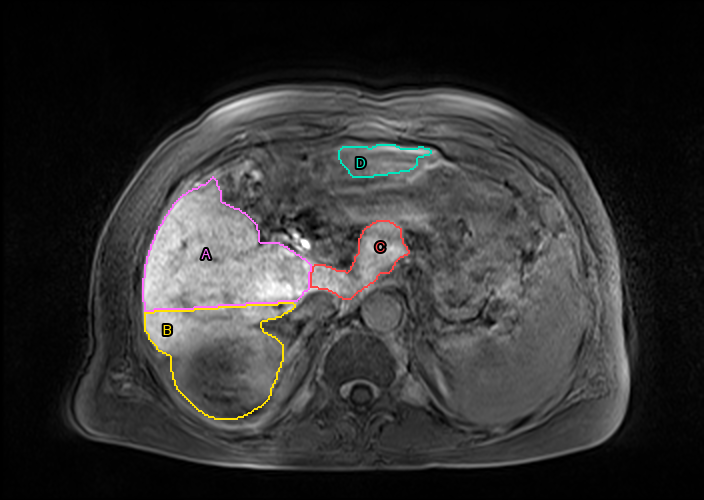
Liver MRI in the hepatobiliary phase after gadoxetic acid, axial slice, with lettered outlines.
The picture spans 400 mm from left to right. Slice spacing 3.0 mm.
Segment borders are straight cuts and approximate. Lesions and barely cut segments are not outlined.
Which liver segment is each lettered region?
A: segment V
B: segment VI
C: segment I
D: segment III